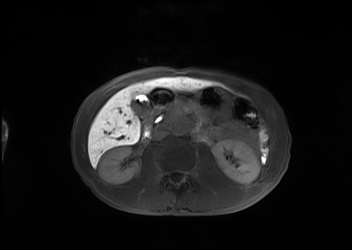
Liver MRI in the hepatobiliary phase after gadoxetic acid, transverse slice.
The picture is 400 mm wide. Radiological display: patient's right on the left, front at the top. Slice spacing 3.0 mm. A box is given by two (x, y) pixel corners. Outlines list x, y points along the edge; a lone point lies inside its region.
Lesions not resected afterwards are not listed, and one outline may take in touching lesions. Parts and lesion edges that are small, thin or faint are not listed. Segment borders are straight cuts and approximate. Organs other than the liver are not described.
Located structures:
- S3: outline (172, 77) (186, 77) (205, 80) (209, 82) (214, 82) (216, 84) (191, 89) (178, 89) (160, 86) (158, 87) (158, 80) (160, 78)
- S4: outline (155, 80) (157, 80) (157, 87) (153, 87) (143, 92) (134, 91) (131, 86) (135, 84) (143, 84)
- S5: outline (130, 86) (133, 91) (131, 93) (130, 107) (139, 121) (140, 131) (92, 125) (93, 120) (104, 105) (113, 96)
- S6: outline (91, 126) (136, 131) (140, 132) (140, 137) (137, 141) (128, 145) (116, 145) (108, 148) (94, 166) (91, 163) (88, 154) (88, 136)